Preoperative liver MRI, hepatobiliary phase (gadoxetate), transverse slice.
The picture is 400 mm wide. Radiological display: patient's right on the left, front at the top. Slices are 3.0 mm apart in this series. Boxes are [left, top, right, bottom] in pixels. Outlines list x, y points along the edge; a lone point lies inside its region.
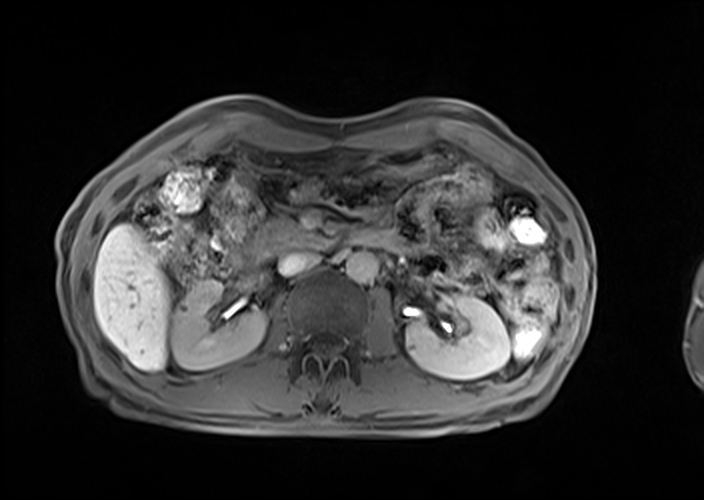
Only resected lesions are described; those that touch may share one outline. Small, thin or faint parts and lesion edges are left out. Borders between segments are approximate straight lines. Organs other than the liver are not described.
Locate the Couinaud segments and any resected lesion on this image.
Couinaud segment V is seen at (125, 258). Couinaud segment VI lies at (134, 317).